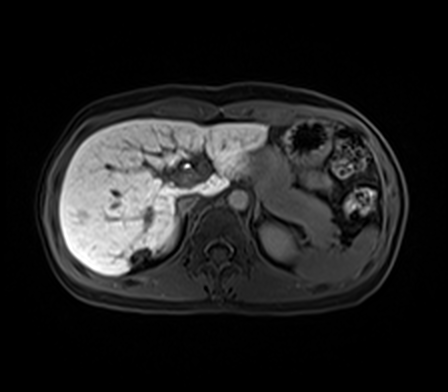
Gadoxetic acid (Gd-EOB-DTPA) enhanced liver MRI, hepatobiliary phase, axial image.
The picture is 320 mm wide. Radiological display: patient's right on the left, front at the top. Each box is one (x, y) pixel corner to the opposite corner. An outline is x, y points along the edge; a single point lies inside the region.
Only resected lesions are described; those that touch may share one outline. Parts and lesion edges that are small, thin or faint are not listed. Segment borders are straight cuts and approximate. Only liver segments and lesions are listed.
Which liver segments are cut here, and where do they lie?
S1 is seen at (216, 183). S3 lies at (228, 144). S4 is seen at (184, 136). S5 lies at (116, 160). S6 lies at (110, 233). Lesion: (128, 248) to (151, 267), lying in S6, 20 mm across on this slice, darker than the surrounding parenchyma.